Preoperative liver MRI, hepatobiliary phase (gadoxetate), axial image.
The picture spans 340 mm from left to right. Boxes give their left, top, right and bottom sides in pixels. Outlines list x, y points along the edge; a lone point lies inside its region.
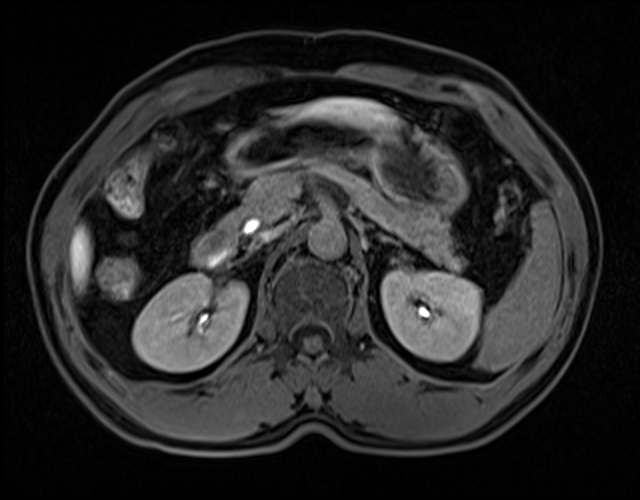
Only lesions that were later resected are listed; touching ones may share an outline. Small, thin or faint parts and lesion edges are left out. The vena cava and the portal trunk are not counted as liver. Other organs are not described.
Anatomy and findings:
- Liver: left=72, top=230, right=87, bottom=279 and left=292, top=98, right=393, bottom=127
- Spleen: outline (540, 204) (549, 208) (559, 254) (555, 299) (551, 300) (555, 303) (547, 327) (515, 361) (503, 367) (480, 367) (484, 320) (490, 310) (500, 307) (528, 261) (534, 247) (534, 208)
- Right paraspinal musculature: left=134, top=364, right=307, bottom=441
- Left paraspinal musculature: left=320, top=364, right=487, bottom=437
This slice passes through no resected lesion.